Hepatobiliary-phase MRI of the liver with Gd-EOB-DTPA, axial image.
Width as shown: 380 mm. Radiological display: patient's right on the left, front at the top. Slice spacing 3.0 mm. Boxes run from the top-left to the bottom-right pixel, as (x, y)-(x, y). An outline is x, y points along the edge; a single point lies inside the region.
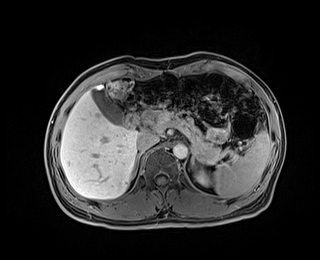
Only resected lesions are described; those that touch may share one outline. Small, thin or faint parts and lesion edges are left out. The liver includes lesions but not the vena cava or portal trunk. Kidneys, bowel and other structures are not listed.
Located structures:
- Liver: outline (88, 90) (91, 92) (91, 96) (100, 112) (109, 121) (116, 126) (127, 128) (136, 132) (136, 152) (132, 163) (129, 184) (122, 194) (113, 198) (100, 199) (80, 195) (65, 175) (61, 161) (61, 138) (69, 113) (78, 100)
- Spleen: outline (260, 133) (265, 133) (268, 137) (268, 151) (259, 173) (244, 190) (234, 195) (221, 195) (216, 189) (217, 170) (224, 166) (230, 166) (233, 162) (244, 156)